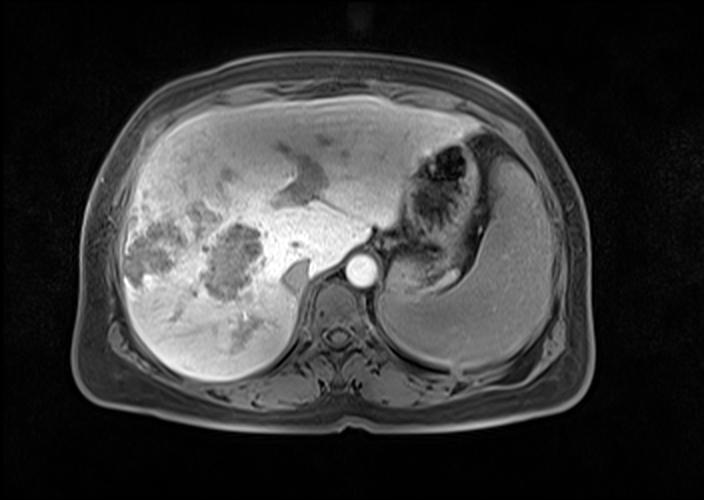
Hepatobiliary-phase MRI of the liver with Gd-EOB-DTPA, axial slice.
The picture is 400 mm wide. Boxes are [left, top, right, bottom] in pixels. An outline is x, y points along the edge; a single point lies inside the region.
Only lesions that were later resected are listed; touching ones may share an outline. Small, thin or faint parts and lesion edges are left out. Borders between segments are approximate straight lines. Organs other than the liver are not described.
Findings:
- Segment 1: outline 310,202 335,206 371,224 371,235 363,243 350,249 335,265 314,275 313,279 308,279 308,262 294,257 296,244 292,239 294,218
- Segment 2: [318, 92, 481, 229]
- Segment 4: outline 272,98 317,98 321,116 323,165 310,165 297,182 299,193 309,205 295,214 291,237 180,127 180,122 186,118 222,104 241,106
- Segment 7: [126, 276, 297, 381]
- Segment 8: outline 170,124 179,124 293,240 295,259 285,275 138,289 128,291 126,297 126,288 120,281 120,236 130,190 154,142
- Liver lesion 1: [122, 188, 187, 289]; lying in segment 8; longest diameter 58 mm here
- Liver lesion 2: [200, 222, 263, 299]; in segment 8; 47 mm across on this slice; darker than the surrounding parenchyma